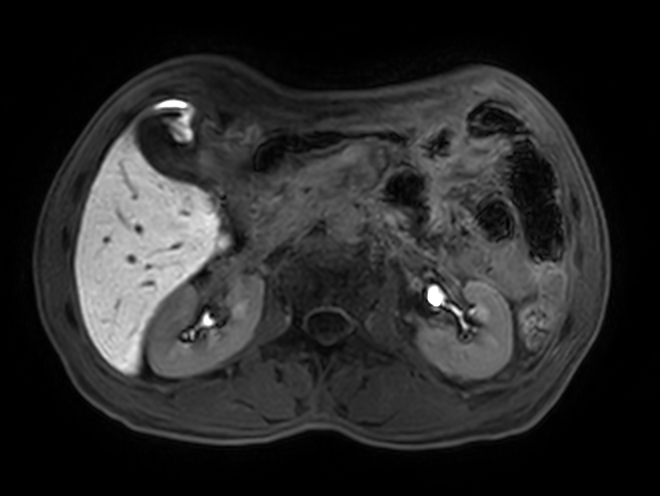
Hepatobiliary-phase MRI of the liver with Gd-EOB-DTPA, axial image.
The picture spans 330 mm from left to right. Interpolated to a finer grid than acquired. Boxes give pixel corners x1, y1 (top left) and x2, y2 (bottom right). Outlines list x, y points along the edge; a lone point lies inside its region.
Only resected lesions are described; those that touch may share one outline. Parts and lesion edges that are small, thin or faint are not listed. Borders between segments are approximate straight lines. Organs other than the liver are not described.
Segment V: x1=76 y1=134 x2=217 y2=261. Segment VI is seen at outline 172,256 207,259 159,300 143,326 135,369 122,371 100,353 88,333 80,307 76,262.